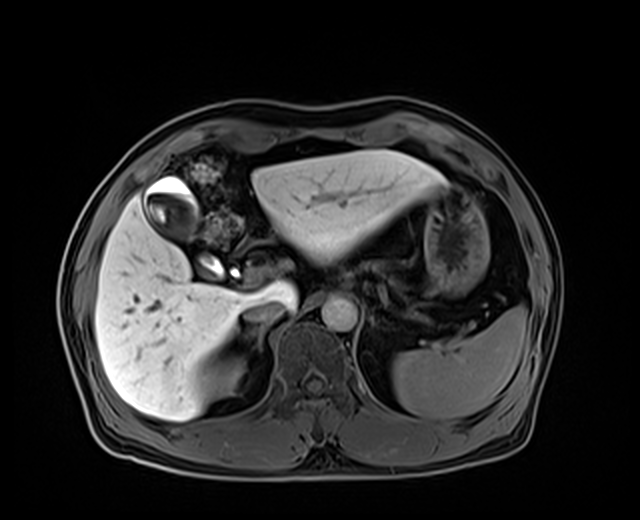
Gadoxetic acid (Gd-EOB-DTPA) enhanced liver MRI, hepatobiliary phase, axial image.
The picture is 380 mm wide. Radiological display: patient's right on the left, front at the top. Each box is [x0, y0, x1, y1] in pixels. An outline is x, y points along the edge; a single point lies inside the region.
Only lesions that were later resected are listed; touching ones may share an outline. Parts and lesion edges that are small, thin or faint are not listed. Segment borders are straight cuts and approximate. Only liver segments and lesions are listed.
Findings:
- Segment I: [250, 280, 297, 311]
- Segment III: [250, 148, 449, 267]
- Segment V: outline 126,208 145,214 149,225 185,254 191,266 189,277 198,286 221,286 247,298 249,303 239,317 228,319 96,307 100,295 98,290 102,285 106,242
- Segment VI: [94, 308, 239, 421]